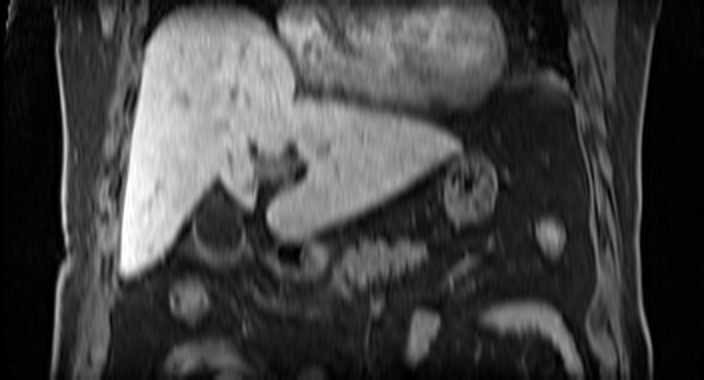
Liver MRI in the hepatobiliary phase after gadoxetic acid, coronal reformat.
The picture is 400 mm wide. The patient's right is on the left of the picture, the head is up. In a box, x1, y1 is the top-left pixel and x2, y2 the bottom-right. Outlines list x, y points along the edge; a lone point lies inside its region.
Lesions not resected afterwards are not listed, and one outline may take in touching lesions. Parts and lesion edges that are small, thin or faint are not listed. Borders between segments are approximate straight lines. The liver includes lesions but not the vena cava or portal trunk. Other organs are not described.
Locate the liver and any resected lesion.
The liver is seen at outline 196,0 225,0 259,17 295,75 291,106 412,116 460,137 459,151 400,194 317,231 310,242 277,242 266,209 281,190 304,183 309,163 298,157 256,163 250,210 211,178 177,228 175,246 121,284 124,186 146,48 167,16.
This slice passes through no resected lesion.